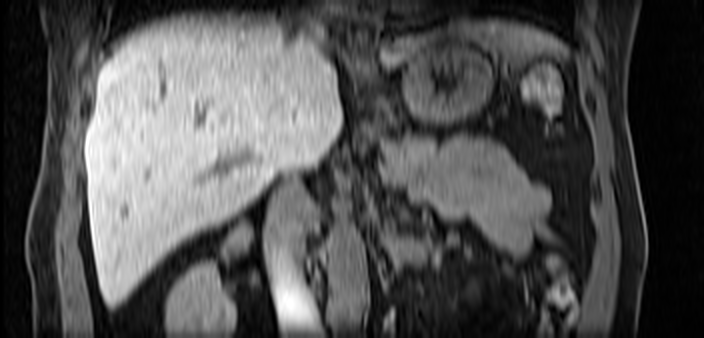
Preoperative liver MRI, hepatobiliary phase (gadoxetate), coronal reformat.
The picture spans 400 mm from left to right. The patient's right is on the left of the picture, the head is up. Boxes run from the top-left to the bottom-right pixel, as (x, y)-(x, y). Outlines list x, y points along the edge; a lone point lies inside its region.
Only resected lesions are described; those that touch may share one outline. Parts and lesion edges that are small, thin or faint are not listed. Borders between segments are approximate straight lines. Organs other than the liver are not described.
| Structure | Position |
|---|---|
| segment I | (308, 117) |
| segment V | (148, 187) |
| segment VIII | (190, 68) |